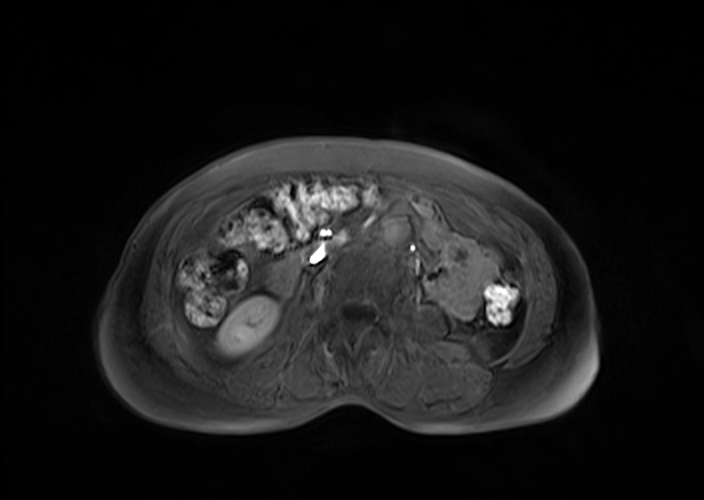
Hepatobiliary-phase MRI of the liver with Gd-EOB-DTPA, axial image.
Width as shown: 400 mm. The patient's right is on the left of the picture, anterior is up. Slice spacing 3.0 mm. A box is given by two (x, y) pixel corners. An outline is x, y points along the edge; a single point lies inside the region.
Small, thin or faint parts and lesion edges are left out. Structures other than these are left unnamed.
{"right paraspinal muscle group (erector spinae)": "(293, 375)", "left paraspinal muscle group (erector spinae)": "(368, 340)-(487, 411)"}